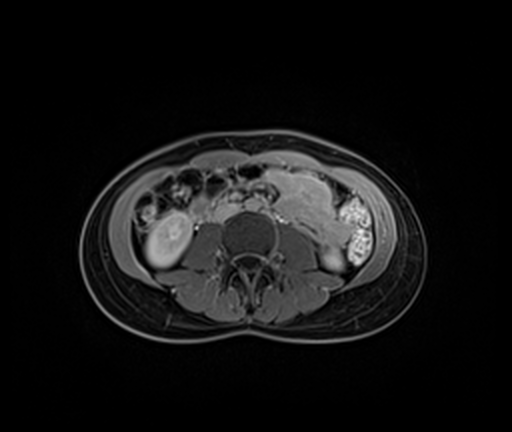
Hepatobiliary-phase MRI of the liver with Gd-EOB-DTPA, transverse slice.
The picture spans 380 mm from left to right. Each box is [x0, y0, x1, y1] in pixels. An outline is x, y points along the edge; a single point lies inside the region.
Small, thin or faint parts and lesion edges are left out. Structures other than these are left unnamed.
Right paraspinal muscle group: outline 196,282 219,282 220,292 224,288 233,288 239,294 239,303 243,306 245,315 235,321 218,321 208,317 203,309 192,311 184,307 176,299 176,290. The left paraspinal muscle group lies at outline 294,276 314,290 327,290 327,301 309,313 298,311 295,317 287,321 276,321 275,317 271,321 256,319 254,310 262,307 262,292 268,286 279,286 283,292 284,278 291,284.